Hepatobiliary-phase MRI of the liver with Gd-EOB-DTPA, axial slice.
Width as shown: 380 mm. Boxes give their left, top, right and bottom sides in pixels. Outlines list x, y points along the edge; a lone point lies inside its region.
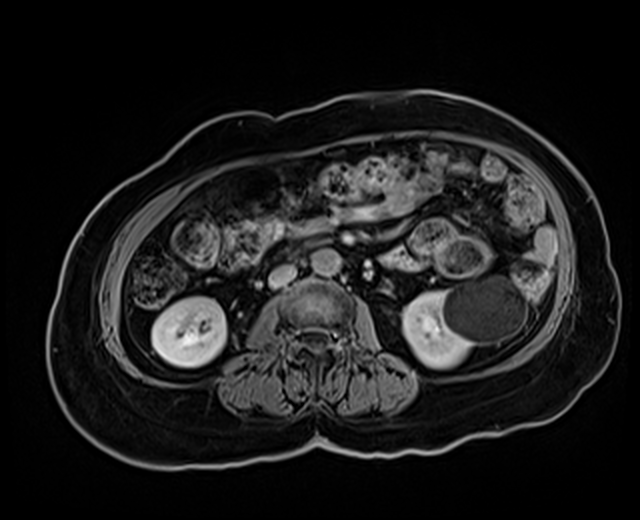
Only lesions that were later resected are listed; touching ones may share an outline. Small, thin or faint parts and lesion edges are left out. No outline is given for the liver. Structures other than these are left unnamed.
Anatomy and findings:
- Right paraspinal muscle group: outline (294, 370) (305, 376) (307, 387) (299, 401) (291, 402) (291, 413) (287, 415) (268, 413) (261, 405) (244, 409) (228, 407) (220, 401) (218, 386) (230, 376) (275, 372) (283, 380)
- Left paraspinal muscle group: outline (330, 368) (341, 368) (348, 376) (356, 372) (363, 372) (366, 376) (385, 372) (403, 378) (411, 374) (417, 382) (417, 393) (411, 403) (393, 413) (368, 407) (361, 413) (340, 415) (336, 402) (330, 401) (322, 389) (324, 376)